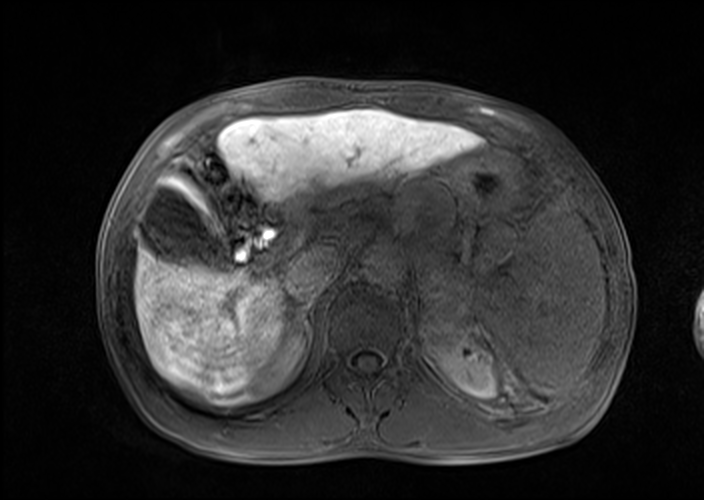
Liver MRI in the hepatobiliary phase after gadoxetic acid, axial image.
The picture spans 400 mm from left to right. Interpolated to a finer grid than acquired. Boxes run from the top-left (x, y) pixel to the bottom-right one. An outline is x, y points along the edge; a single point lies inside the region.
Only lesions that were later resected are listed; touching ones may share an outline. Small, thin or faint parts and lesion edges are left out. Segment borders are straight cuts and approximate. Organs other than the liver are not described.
Findings:
- Segment III: outline 356,108 379,108 414,120 451,124 481,136 485,143 411,175 364,179 331,191 302,193 277,201 262,197 249,183 234,177 218,153 218,132 248,116 309,116
- Segment V: outline 140,244 151,250 156,258 184,268 273,278 281,282 285,301 140,325 136,313 136,260
- Segment VI: outline 278,302 289,306 283,318 289,326 285,345 271,369 245,397 231,403 194,401 166,383 152,369 154,362 144,345 140,326
- Lesion: outline 164,300 191,300 201,318 201,355 181,369 164,363 148,319 154,304; located in segment VI, partly also segment V; 41 mm across on this slice